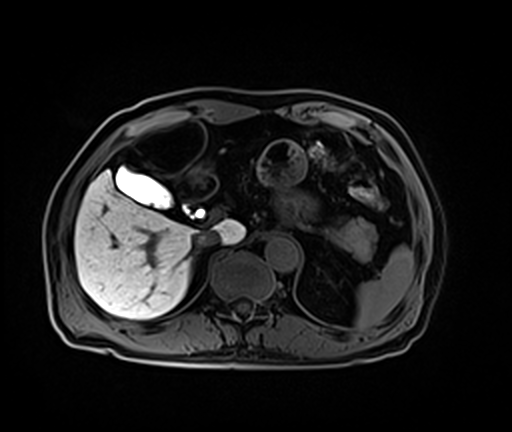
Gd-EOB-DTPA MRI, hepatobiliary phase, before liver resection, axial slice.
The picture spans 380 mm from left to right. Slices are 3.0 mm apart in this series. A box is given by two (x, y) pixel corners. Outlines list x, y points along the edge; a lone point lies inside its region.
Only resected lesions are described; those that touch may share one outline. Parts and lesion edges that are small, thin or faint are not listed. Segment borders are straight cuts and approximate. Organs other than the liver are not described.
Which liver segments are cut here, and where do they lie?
Couinaud segment I: outline (226, 218) (237, 220) (245, 228) (245, 235) (237, 243) (224, 243) (214, 227). Couinaud segment V lies at outline (106, 170) (111, 174) (113, 189) (120, 196) (189, 228) (189, 243) (158, 245) (158, 236) (154, 233) (147, 243) (106, 243) (76, 247) (76, 218) (84, 194) (88, 186). Couinaud segment VI is seen at outline (106, 244) (145, 244) (145, 249) (150, 254) (156, 246) (189, 244) (185, 254) (189, 264) (187, 285) (181, 299) (171, 309) (145, 319) (122, 317) (106, 311) (90, 297) (80, 283) (76, 263) (76, 248).